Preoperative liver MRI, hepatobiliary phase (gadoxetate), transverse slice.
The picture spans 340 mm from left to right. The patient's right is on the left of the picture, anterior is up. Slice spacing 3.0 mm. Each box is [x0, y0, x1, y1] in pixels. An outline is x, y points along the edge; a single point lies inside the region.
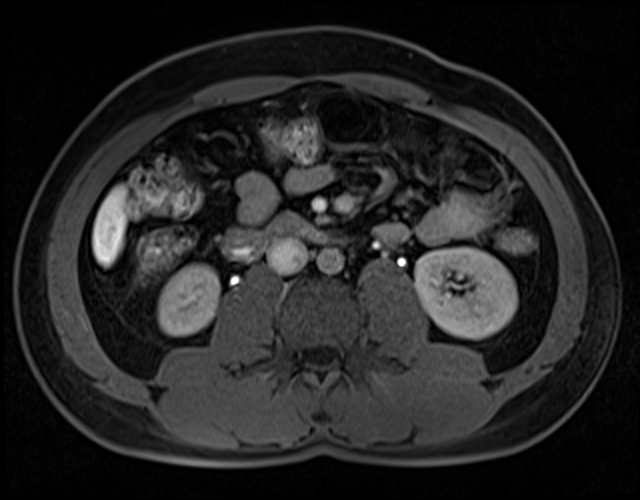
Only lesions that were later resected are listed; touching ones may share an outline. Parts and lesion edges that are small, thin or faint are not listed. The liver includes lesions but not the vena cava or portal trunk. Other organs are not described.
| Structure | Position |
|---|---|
| liver | [94, 188, 125, 263] |
| right paraspinal musculature | [160, 378, 311, 443] |
| left paraspinal musculature | [328, 370, 489, 443] |